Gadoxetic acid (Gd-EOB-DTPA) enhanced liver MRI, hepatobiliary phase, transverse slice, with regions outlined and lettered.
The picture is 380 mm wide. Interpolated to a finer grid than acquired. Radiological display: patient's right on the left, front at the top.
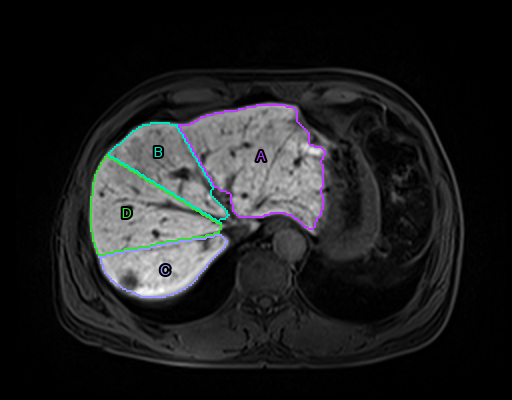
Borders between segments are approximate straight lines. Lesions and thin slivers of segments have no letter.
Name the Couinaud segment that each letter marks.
A: segment 2
B: segment 4
C: segment 7
D: segment 8